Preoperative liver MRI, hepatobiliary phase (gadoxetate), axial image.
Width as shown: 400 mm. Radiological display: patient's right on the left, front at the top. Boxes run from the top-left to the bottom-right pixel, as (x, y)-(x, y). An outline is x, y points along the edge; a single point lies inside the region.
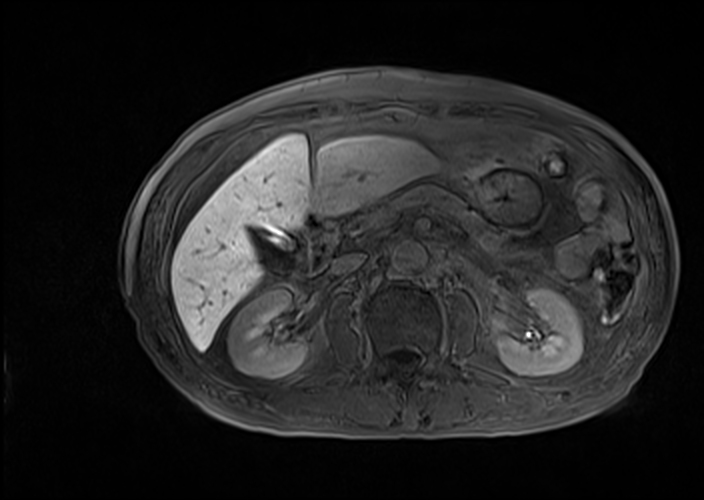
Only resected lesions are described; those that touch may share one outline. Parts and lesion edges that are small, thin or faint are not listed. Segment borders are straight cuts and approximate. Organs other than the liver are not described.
S3 occupies outline (360, 134) (411, 138) (427, 146) (439, 158) (441, 169) (439, 173) (424, 175) (397, 191) (354, 205) (347, 213) (322, 213) (314, 187) (318, 152) (334, 140). S4 lies at outline (298, 132) (305, 134) (309, 142) (309, 167) (313, 176) (313, 213) (303, 229) (296, 229) (240, 169) (274, 142). S5 lies at outline (240, 170) (295, 229) (252, 227) (249, 230) (255, 259) (265, 269) (172, 267) (174, 250) (190, 220) (214, 192). S6: outline (172, 268) (243, 268) (265, 270) (265, 275) (241, 301) (221, 316) (207, 345) (200, 349) (186, 333) (170, 291).
No lesion that was later resected is cut by this slice.